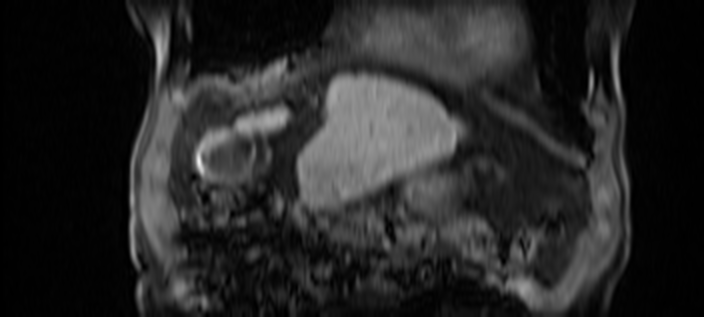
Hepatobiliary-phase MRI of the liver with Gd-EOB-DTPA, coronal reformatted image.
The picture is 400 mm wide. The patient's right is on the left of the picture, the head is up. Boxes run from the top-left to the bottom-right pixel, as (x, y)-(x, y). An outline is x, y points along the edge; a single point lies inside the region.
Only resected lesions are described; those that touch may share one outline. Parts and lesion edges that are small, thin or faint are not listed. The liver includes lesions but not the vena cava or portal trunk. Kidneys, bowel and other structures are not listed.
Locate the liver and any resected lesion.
The liver is seen at (238, 106)-(285, 131) and (298, 74)-(457, 210).
No lesion that was later resected is cut by this slice.